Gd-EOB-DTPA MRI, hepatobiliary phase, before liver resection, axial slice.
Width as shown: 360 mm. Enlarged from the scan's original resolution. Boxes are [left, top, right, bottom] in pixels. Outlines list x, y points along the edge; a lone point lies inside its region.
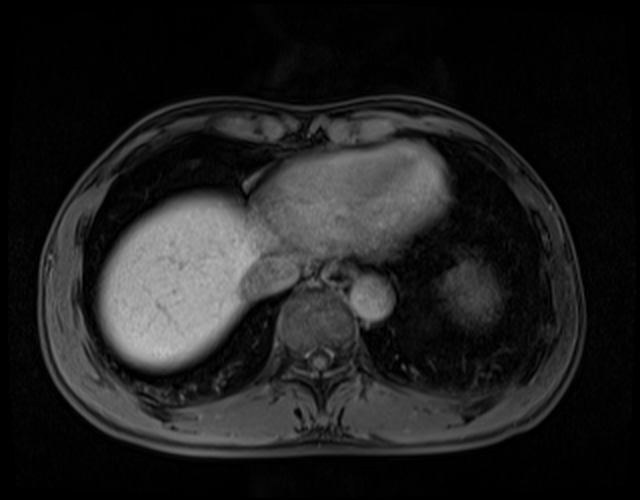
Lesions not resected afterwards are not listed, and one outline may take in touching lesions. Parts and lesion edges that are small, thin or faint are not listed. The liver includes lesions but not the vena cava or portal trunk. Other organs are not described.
{"liver": "[100, 196, 273, 367]"}
This slice passes through no resected lesion.